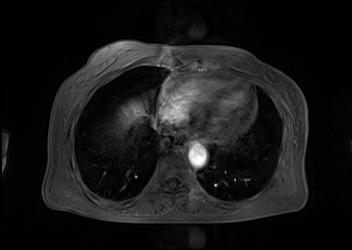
Preoperative liver MRI, hepatobiliary phase (gadoxetate): 5 axial images, cranial to caudal.
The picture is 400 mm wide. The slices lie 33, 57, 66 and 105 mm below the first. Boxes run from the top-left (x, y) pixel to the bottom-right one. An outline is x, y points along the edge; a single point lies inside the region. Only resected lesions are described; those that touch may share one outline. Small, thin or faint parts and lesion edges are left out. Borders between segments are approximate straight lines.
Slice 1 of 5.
Seen here: segment VIII.
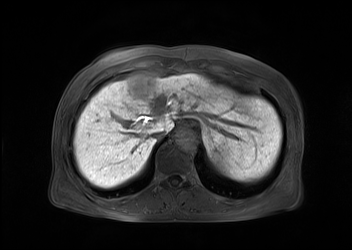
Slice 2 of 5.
Seen here: segments I, II, IV, VII and VIII. Liver lesion at (125, 73) to (159, 102), in segment IV, 40 mm across on this slice, darker than the surrounding parenchyma.
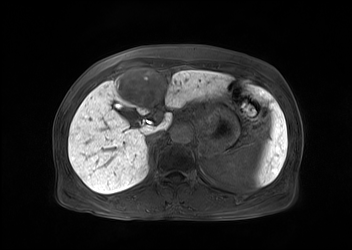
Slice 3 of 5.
Seen here: segments I, III, IV, V and VI. Liver lesion at (115, 68) to (167, 107), located in segment IV, longest diameter 61 mm here, hypointense relative to the liver.
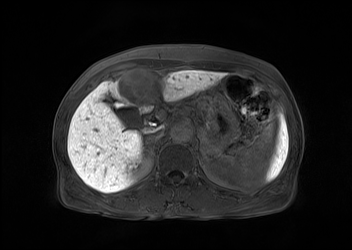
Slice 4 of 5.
Seen here: segments I, III, IV, V and VI. Liver lesion at (116, 69) to (162, 105), located in segment IV, 55 mm across on this slice, hypointense relative to the liver.
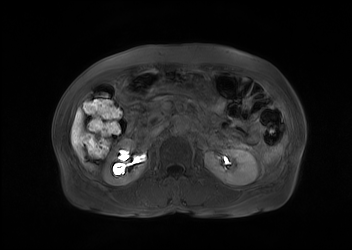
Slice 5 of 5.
Seen here: the liver.
Impression: liver lesion in segment IV, up to 62 mm across; later resected. Pathology result on record: hepatocellular carcinoma. Pathology of the surrounding liver: fibrosis or cirrhosis.